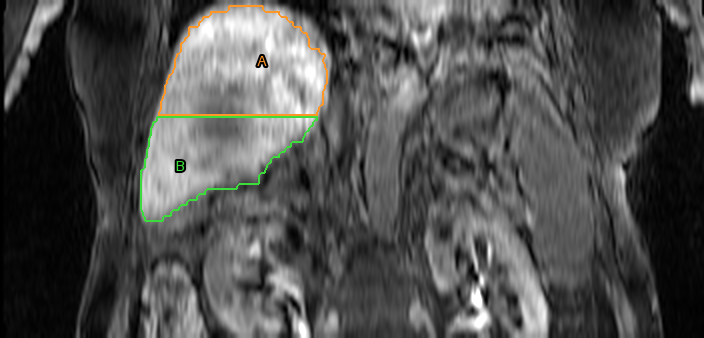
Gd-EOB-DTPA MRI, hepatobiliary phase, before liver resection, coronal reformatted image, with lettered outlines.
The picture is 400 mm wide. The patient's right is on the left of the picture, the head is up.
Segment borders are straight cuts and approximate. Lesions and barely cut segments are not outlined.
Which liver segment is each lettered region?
A: segment VII (right posterior section, superior)
B: segment VI (right posterior section, inferior)